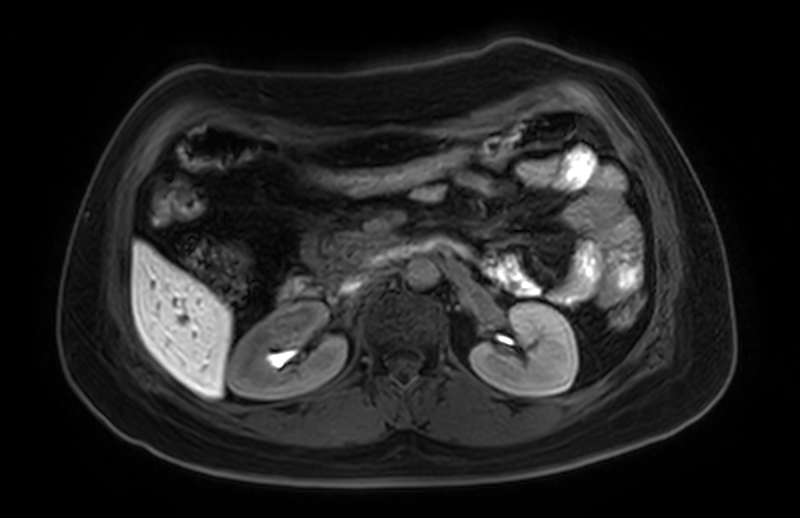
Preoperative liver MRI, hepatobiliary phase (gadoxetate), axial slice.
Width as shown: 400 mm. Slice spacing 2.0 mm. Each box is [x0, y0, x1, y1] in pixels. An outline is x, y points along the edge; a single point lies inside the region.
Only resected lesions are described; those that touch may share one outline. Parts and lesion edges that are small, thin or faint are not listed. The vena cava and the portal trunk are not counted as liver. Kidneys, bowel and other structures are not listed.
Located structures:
- Liver: [132, 242, 229, 395]
- Right paraspinal muscle group (erector spinae): [246, 390, 397, 445]
- Left paraspinal muscle group (erector spinae): [410, 384, 563, 445]